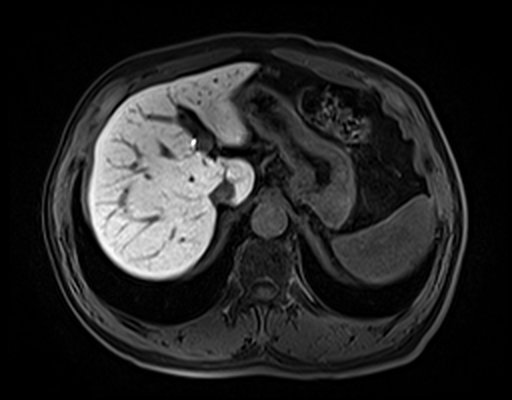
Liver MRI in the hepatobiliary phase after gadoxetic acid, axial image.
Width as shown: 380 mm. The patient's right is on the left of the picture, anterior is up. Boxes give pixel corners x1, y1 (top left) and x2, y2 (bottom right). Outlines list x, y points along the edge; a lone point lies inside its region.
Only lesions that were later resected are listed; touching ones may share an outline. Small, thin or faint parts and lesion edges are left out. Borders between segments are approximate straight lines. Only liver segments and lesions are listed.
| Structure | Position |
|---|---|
| segment I | outline 216,158 239,158 251,166 253,185 251,191 239,203 232,203 234,186 227,179 217,185 212,181 208,173 208,162 |
| segment III | outline 236,62 249,62 257,64 257,67 229,94 235,115 243,126 243,137 239,143 226,143 202,121 196,110 192,109 178,80 |
| segment IV | outline 176,80 191,107 180,103 177,106 175,121 191,138 191,149 209,160 207,171 202,171 174,155 133,123 114,117 114,112 130,96 146,88 |
| segment VII | outline 206,198 215,210 211,237 203,253 187,269 169,277 142,277 118,265 100,245 92,225 92,220 101,220 118,214 163,210 |
| segment VIII | outline 112,116 133,124 174,156 202,172 207,172 215,187 205,199 163,209 118,213 101,219 92,219 88,192 94,169 94,152 96,142 |
No resected lesion lies on this slice.